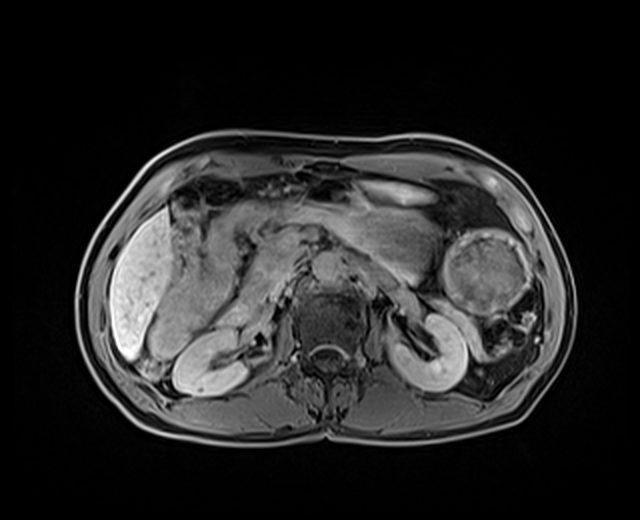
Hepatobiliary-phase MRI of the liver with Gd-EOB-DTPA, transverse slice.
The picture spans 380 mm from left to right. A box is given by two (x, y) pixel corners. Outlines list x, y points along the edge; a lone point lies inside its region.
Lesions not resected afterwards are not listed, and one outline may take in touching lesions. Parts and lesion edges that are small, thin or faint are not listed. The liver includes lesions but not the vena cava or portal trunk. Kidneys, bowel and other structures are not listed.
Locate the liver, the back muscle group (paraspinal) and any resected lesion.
The liver lies at (110, 206)-(169, 361) and (358, 180)-(439, 205). The right back muscle group (paraspinal) occupies (176, 376)-(323, 431). The left back muscle group (paraspinal) occupies (334, 384)-(477, 433).
No lesion that was later resected is cut by this slice.